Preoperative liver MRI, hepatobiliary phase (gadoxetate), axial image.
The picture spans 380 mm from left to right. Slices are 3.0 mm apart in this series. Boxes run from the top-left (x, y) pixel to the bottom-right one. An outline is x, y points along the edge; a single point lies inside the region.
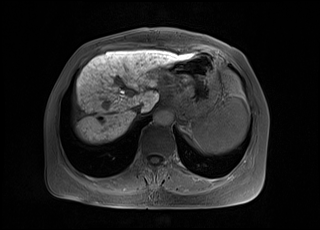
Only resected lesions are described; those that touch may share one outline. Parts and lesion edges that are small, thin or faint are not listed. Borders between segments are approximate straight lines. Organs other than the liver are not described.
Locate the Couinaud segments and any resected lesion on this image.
Segment I is seen at outline 142,91 152,91 157,93 158,95 157,101 150,110 145,112 143,112 141,110 141,104 131,105 129,101 130,98. Segment III: outline 138,50 165,51 176,55 192,54 193,56 153,67 148,71 148,76 154,81 154,84 152,86 144,85 136,88 133,85 119,51. Segment IV lies at outline 117,51 118,51 133,86 128,84 123,77 115,75 113,84 117,88 115,92 94,79 81,73 84,67 93,58 108,52. Segment VII: outline 124,109 129,109 134,113 134,116 126,129 118,136 108,140 92,142 84,139 77,132 76,127 78,122 89,113. Segment VIII is seen at outline 81,74 114,92 120,99 128,101 131,106 129,108 116,110 86,112 80,106 77,96 77,79.